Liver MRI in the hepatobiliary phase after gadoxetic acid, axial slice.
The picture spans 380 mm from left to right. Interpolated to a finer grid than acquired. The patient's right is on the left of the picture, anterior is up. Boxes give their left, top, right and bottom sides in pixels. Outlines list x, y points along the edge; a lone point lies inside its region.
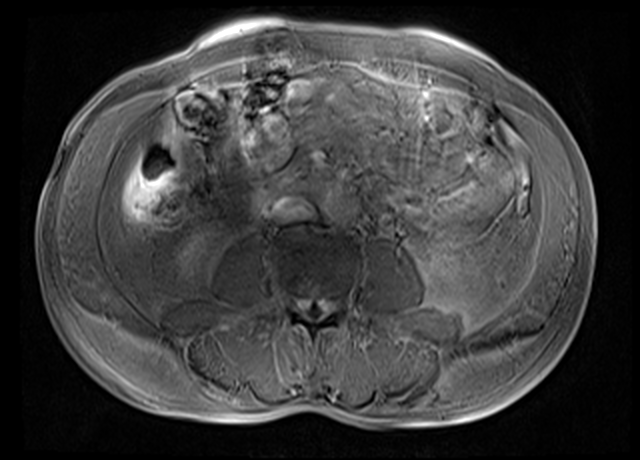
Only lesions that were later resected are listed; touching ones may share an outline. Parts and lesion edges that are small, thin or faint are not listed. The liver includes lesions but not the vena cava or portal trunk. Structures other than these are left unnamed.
The liver lies at left=124, top=140, right=173, bottom=217. The right paraspinal muscle group occupies left=192, top=332, right=301, bottom=403. The left paraspinal muscle group lies at left=320, top=336, right=433, bottom=405.
This slice passes through no resected lesion.